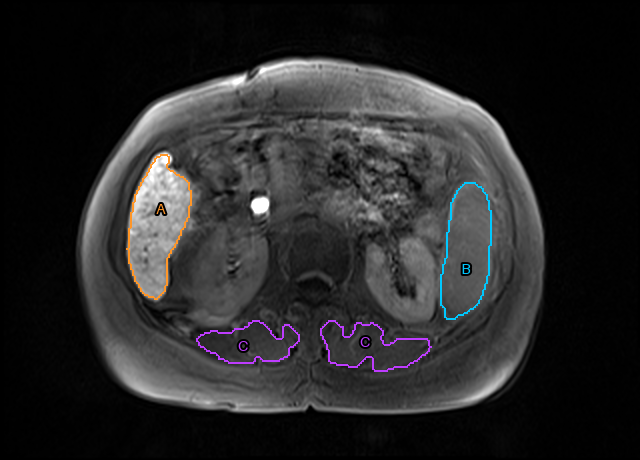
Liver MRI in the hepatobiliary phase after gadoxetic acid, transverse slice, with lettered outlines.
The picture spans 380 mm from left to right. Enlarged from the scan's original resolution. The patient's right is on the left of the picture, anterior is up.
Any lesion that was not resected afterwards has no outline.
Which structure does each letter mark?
A: liver
B: spleen
C: paraspinal muscle group (erector spinae)